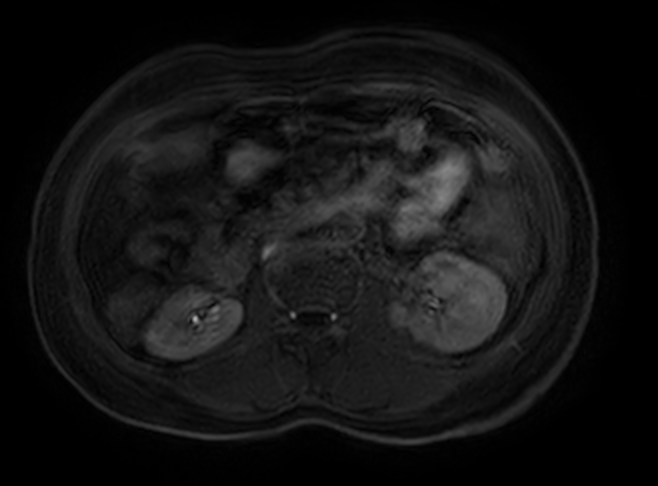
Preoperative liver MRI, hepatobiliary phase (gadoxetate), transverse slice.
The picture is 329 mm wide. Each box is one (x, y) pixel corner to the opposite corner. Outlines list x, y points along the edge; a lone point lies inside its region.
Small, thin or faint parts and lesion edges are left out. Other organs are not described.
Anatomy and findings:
- Spleen: outline 488,192 497,192 505,196 511,207 519,212 523,220 523,229 517,239 509,243 500,243 495,239 482,239 472,233 468,225 468,216 478,198